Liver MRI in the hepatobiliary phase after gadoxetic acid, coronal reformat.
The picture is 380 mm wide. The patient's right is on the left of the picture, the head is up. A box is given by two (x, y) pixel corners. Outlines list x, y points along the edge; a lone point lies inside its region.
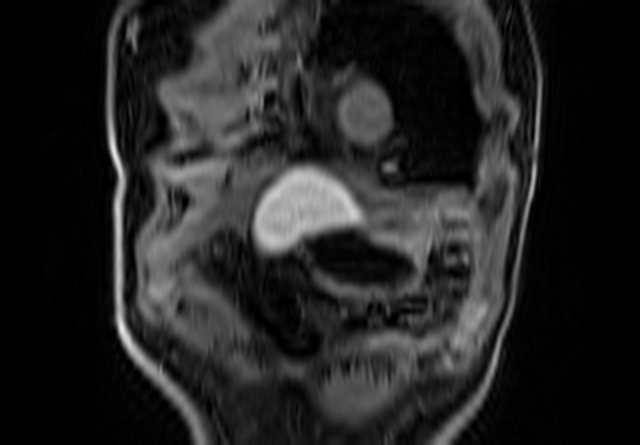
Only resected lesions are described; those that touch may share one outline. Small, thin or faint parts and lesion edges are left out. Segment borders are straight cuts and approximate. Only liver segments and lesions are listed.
Anatomy and findings:
- Segment II: (272, 167)-(343, 191)
- Segment III: (254, 192)-(357, 252)
No resected lesion lies on this slice.